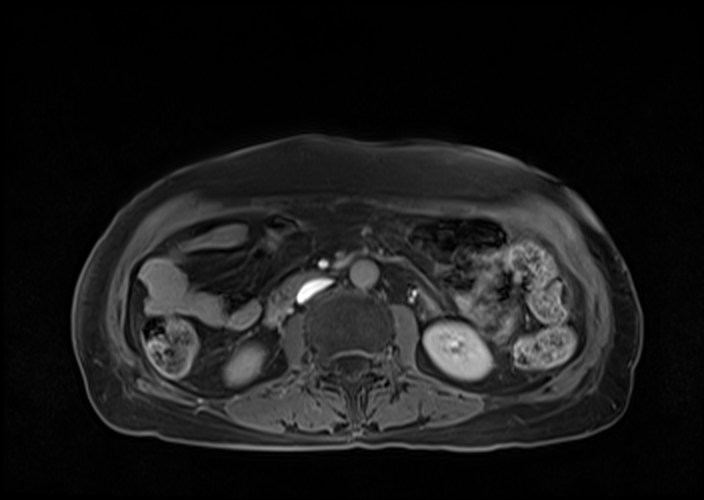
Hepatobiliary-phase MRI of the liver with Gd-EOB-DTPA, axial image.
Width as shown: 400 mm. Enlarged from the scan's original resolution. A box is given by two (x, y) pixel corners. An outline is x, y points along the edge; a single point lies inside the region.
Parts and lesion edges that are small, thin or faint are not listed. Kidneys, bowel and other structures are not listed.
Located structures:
- Right back muscle group (paraspinal): outline (290, 390) (304, 394) (331, 392) (339, 396) (345, 410) (341, 421) (331, 429) (304, 431) (295, 423) (286, 423) (282, 419) (279, 422) (283, 426) (281, 429) (262, 429) (246, 425) (228, 413) (228, 404) (236, 400) (271, 398)
- Left back muscle group (paraspinal): outline (412, 386) (440, 396) (473, 398) (479, 405) (471, 415) (439, 425) (418, 417) (401, 425) (382, 427) (370, 419) (366, 408) (372, 390) (385, 388) (389, 392) (387, 399) (397, 402) (400, 392)